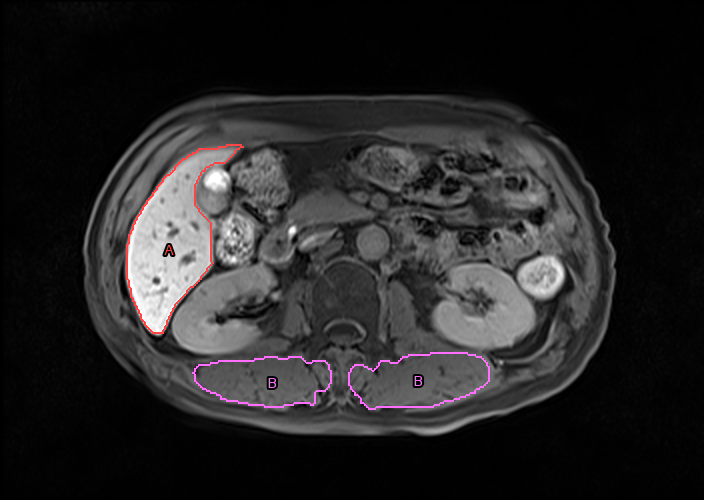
Hepatobiliary-phase MRI of the liver with Gd-EOB-DTPA, axial image, with regions outlined and lettered.
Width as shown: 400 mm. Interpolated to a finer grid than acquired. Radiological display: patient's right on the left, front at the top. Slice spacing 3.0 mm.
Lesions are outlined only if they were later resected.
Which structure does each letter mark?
A: liver
B: paraspinal musculature